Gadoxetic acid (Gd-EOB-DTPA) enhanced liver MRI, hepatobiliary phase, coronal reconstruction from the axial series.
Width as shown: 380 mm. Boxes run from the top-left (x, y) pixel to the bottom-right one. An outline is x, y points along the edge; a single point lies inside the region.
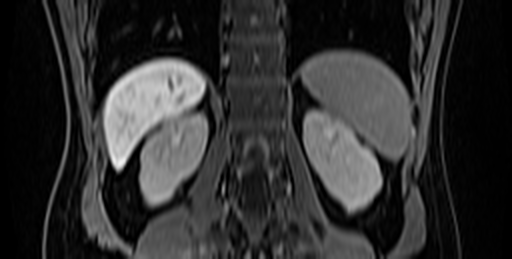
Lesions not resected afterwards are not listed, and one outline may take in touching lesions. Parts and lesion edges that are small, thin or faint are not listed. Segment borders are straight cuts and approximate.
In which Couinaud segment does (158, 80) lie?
Couinaud segment VII.
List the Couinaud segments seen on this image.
Couinaud segments VI and VII.
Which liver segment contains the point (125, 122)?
Couinaud segment VI.
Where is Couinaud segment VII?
Outline 148,61 185,61 187,65 193,65 205,82 199,99 108,100 110,90 121,77 136,69 138,65 146,65.